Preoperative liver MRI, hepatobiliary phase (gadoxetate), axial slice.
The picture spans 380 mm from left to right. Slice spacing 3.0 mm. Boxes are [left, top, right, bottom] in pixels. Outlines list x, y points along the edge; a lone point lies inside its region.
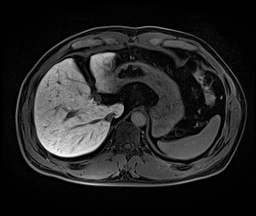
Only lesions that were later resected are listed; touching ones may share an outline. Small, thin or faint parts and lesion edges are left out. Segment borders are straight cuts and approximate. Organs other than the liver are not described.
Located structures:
- Segment I: [102, 103, 123, 117]
- Segment III: [90, 53, 113, 91]
- Segment IV: outline 65,59 71,59 73,61 77,70 81,74 86,84 89,87 89,97 92,101 52,81 45,76 47,72 54,65
- Segment VII: outline 102,119 109,124 107,133 102,141 94,149 77,155 62,156 51,152 41,143 37,134
- Segment VIII: outline 44,76 52,82 91,101 96,105 101,106 105,116 101,119 93,121 37,133 34,118 34,105 37,89
No lesion that was later resected is cut by this slice.